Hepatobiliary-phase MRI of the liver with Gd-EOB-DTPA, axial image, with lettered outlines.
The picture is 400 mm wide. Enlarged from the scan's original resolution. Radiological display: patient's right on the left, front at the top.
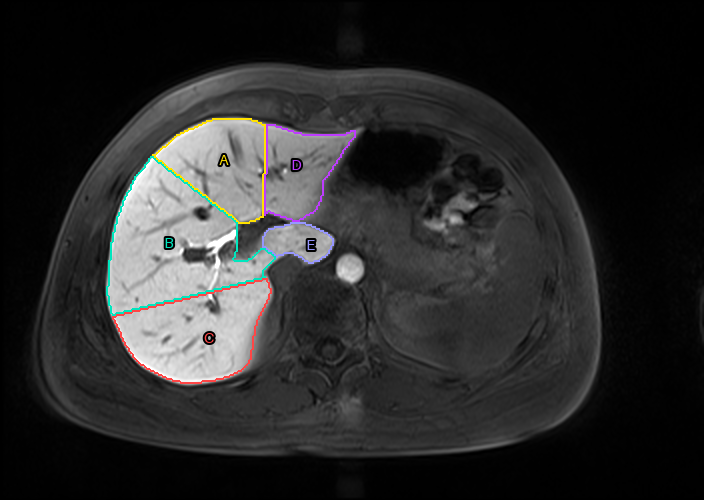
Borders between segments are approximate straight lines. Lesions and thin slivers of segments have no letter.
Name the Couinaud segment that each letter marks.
A: Couinaud segment IV
B: Couinaud segment VIII
C: Couinaud segment VII
D: Couinaud segment III
E: Couinaud segment I